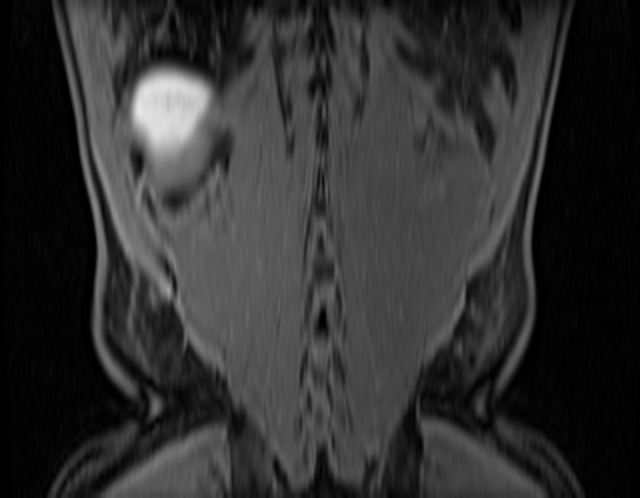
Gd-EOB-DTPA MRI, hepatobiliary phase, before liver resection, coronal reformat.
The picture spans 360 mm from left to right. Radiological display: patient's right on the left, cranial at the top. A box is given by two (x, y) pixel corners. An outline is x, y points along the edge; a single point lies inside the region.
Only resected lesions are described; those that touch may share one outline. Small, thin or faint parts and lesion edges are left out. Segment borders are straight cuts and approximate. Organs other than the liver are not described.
Located structures:
- Segment VI: outline (141, 130) (197, 131) (197, 147) (189, 150) (195, 160) (181, 161) (178, 167) (149, 167) (150, 150) (144, 142) (138, 141)
- Segment VII: outline (149, 68) (186, 68) (189, 75) (215, 88) (213, 110) (199, 119) (197, 130) (143, 130) (134, 122) (132, 88) (136, 76) (146, 75)
No resected lesion lies on this slice.